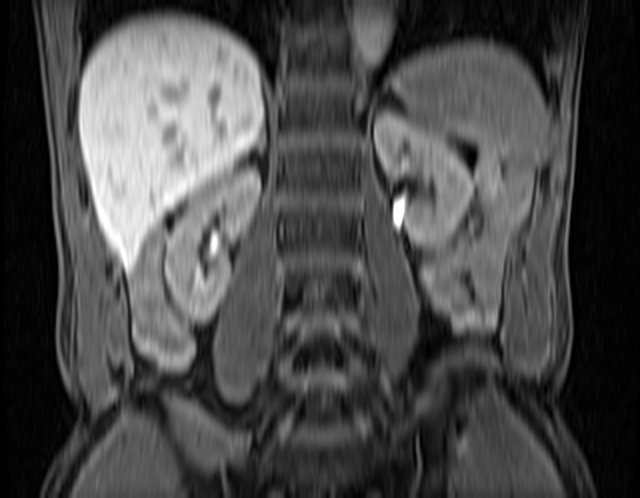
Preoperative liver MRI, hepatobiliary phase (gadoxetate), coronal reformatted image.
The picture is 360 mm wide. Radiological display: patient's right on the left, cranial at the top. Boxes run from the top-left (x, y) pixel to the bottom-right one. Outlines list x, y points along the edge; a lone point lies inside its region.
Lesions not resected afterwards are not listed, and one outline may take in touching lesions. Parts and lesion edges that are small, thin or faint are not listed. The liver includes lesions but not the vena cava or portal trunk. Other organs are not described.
The liver lies at outline 147,12 190,12 193,19 239,38 259,70 263,129 249,154 239,155 222,180 179,198 174,211 163,213 162,223 151,225 137,266 127,273 106,247 94,216 76,101 84,63 100,38 127,19 144,19. Spleen: outline 437,44 500,44 525,63 547,119 532,173 508,172 504,136 485,136 481,142 468,130 445,130 442,117 419,117 396,98 390,76 403,62 424,62 424,51.